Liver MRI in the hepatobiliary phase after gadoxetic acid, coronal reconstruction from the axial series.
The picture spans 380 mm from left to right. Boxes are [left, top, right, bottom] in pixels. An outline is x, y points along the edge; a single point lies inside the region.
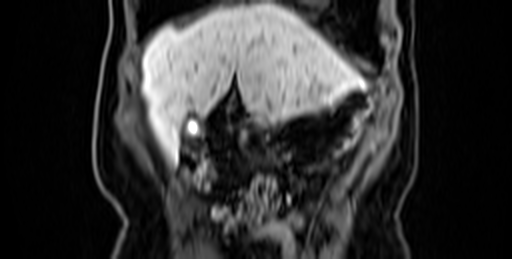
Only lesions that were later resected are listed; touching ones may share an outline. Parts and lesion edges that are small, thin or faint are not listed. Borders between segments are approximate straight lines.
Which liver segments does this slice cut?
Segments II, III, IV, V and VIII.
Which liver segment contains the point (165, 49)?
Segment VIII (right anterior section, superior).
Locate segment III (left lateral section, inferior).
Outline 329,48 359,74 361,83 356,88 351,88 333,104 321,104 311,112 299,112 297,116 287,116 285,120 260,120 254,112 246,108 236,72 236,49.